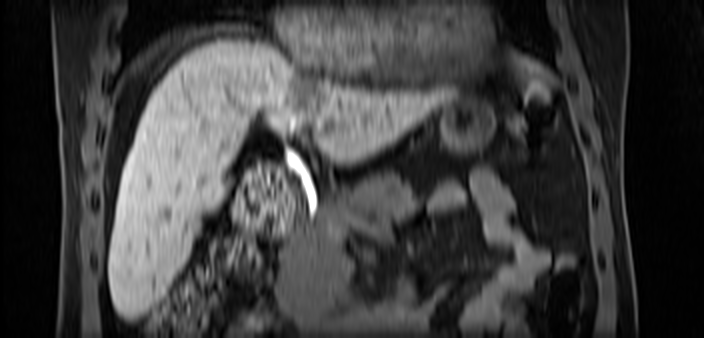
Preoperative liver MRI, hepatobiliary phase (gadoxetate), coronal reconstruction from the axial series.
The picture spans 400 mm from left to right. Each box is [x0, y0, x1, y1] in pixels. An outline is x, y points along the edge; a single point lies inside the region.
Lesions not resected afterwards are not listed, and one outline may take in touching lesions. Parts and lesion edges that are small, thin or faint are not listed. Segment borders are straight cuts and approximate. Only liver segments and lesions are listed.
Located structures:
- Segment 2: outline 314,80 317,85 380,90 383,95 424,95 427,90 454,90 455,93 452,99 441,99 438,110 427,110 425,115 313,116 310,114 313,106 332,104 324,94 312,93
- Segment 3: outline 315,116 425,116 425,120 415,120 390,147 373,152 371,157 363,157 360,163 331,163 314,141 316,133 312,122
- Segment 4: outline 268,48 285,59 291,79 312,79 311,93 325,96 320,105 311,107 310,126 283,126 273,131 268,125 264,111 270,109 268,101 274,98 268,88
- Segment 5: outline 134,137 226,137 223,146 237,151 229,159 229,172 223,175 223,199 201,217 187,262 146,316 121,321 112,304 108,260 122,165
- Segment 8: outline 209,42 258,42 261,48 267,48 267,88 273,96 267,101 269,109 253,115 245,131 238,136 134,136 146,101 156,85 190,48 206,48
- Liver lesion: outline 297,79 314,79 315,83 317,85 317,88 325,96 325,98 324,99 297,99 296,96 292,93 292,85 294,85 296,83; in segment 4; longest diameter 20 mm here; darker than the surrounding parenchyma